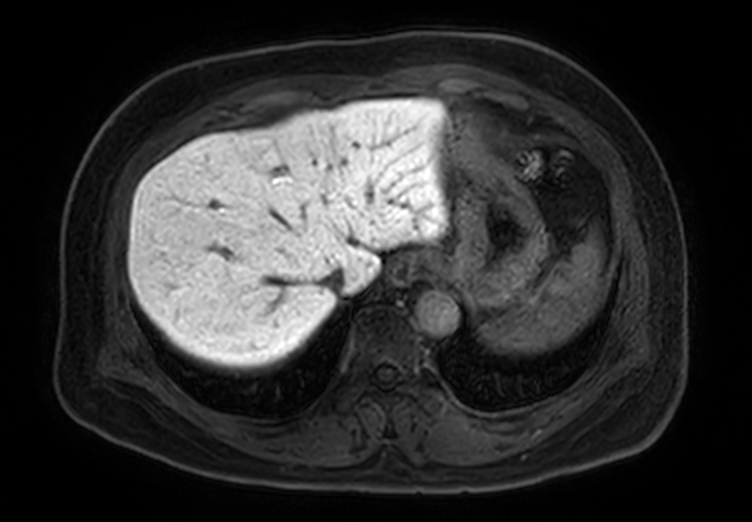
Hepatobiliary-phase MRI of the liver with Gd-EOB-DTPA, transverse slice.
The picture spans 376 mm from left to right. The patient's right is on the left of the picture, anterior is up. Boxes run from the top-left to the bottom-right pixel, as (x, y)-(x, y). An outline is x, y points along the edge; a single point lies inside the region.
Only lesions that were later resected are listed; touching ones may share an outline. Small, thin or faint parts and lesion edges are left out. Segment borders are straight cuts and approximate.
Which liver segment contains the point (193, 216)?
Segment VIII (right anterior section, superior).
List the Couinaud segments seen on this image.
Segments I, II, IV, VII and VIII.
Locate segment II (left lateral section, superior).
Outline (368, 100) (433, 100) (443, 110) (435, 171) (445, 223) (433, 237) (402, 241) (375, 251) (350, 237) (320, 112).
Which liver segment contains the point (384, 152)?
Segment II (left lateral section, superior).
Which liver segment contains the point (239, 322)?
Segment VII (right posterior section, superior).